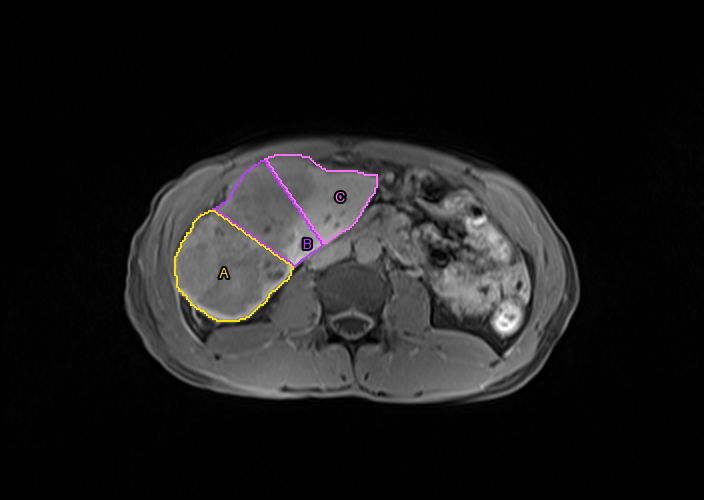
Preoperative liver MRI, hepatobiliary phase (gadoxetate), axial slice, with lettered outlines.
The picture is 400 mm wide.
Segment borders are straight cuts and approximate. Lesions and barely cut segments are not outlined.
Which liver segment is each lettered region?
A: segment 6
B: segment 5
C: segment 4